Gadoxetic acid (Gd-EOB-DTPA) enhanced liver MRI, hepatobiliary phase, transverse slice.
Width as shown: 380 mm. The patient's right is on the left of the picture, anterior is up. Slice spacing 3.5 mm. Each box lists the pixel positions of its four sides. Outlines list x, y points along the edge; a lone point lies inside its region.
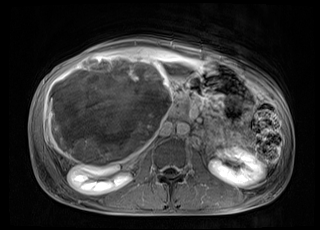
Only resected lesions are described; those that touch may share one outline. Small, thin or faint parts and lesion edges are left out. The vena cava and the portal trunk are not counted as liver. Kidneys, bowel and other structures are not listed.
The liver lies at box left=43, top=46, right=208, bottom=166 and point (255, 86). The right back muscle group (paraspinal) lies at (149, 197). Left back muscle group (paraspinal): left=174, top=184, right=241, bottom=209. The focal liver lesion lies at left=47, top=56, right=171, bottom=166, measuring 151 mm on this slice, darker than the surrounding parenchyma.